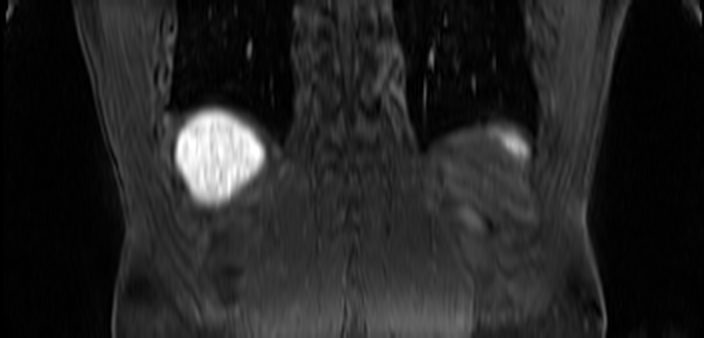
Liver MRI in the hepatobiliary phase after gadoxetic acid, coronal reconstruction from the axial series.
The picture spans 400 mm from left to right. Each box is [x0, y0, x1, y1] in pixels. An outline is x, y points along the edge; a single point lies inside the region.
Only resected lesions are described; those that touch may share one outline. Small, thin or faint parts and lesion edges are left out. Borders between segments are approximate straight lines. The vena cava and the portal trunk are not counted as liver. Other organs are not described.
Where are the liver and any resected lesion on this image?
The liver occupies outline 201,111 224,111 227,116 232,116 241,127 253,133 263,154 255,172 231,189 218,205 207,205 204,200 194,199 194,191 176,157 180,133 and outline 495,127 514,127 515,135 520,137 521,141 525,143 527,157 514,157 514,154 509,152 504,146 502,141 504,133 502,131 495,131.
This slice passes through no resected lesion.